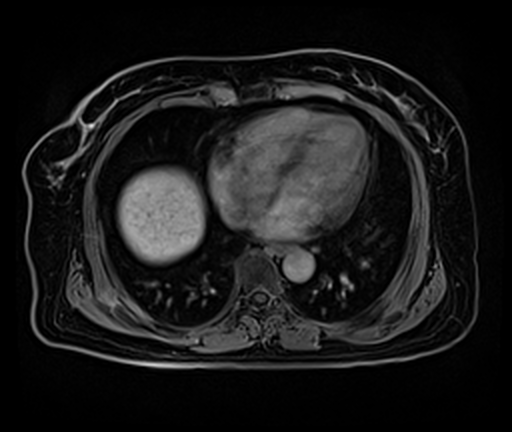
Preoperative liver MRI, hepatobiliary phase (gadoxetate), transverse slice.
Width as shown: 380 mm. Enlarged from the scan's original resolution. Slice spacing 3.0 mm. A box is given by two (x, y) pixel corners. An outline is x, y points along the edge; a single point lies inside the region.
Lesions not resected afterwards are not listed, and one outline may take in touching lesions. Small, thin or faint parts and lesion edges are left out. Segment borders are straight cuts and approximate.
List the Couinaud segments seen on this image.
S4 and S8.
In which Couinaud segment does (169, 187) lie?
S4.
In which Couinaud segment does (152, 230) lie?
S8.
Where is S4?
Outline (152, 170) (177, 170) (185, 174) (195, 184) (199, 192) (201, 211) (192, 211) (183, 207) (154, 203) (153, 201) (124, 195) (128, 184) (132, 180).